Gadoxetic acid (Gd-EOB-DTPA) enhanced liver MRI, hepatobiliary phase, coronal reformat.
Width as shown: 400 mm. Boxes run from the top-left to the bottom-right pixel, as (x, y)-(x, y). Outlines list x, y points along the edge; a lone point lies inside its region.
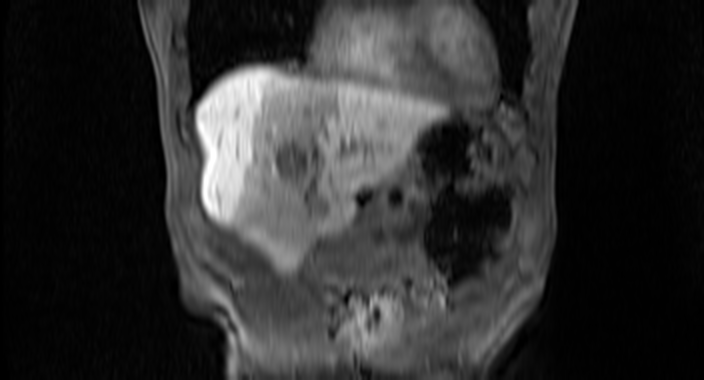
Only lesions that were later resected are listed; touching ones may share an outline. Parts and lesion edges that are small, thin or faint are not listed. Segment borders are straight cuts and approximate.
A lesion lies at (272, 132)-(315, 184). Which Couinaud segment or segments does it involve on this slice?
Segment IV.
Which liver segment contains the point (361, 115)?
Segment II.
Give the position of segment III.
Outline (320, 143) (417, 143) (417, 146) (407, 154) (399, 172) (388, 184) (365, 184) (355, 191) (357, 209) (348, 231) (325, 231) (316, 223) (330, 212) (320, 199) (314, 180) (302, 172) (312, 162).
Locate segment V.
Outline (206, 148) (231, 148) (215, 175) (219, 188) (223, 191) (221, 204) (223, 215) (227, 217) (227, 226) (221, 226) (218, 221) (209, 221) (202, 204) (202, 159).
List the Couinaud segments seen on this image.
Segments II, III, IV, V and VIII.